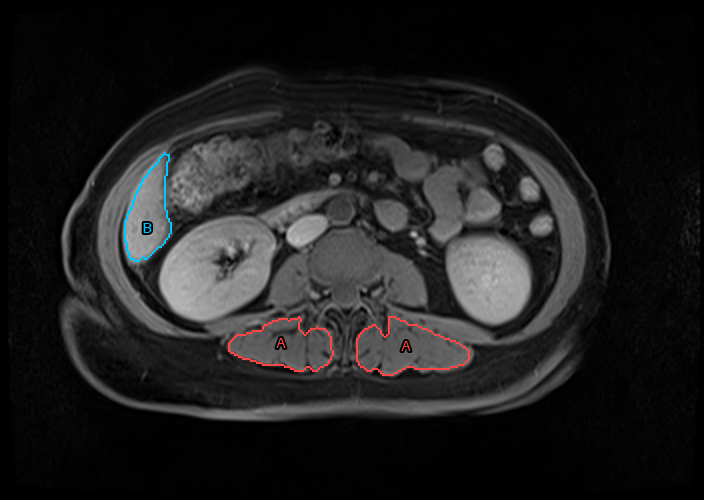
Gd-EOB-DTPA MRI, hepatobiliary phase, before liver resection, axial slice, with lettered outlines.
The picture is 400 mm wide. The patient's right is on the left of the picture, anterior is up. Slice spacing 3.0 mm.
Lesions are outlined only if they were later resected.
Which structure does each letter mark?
A: paraspinal musculature
B: liver